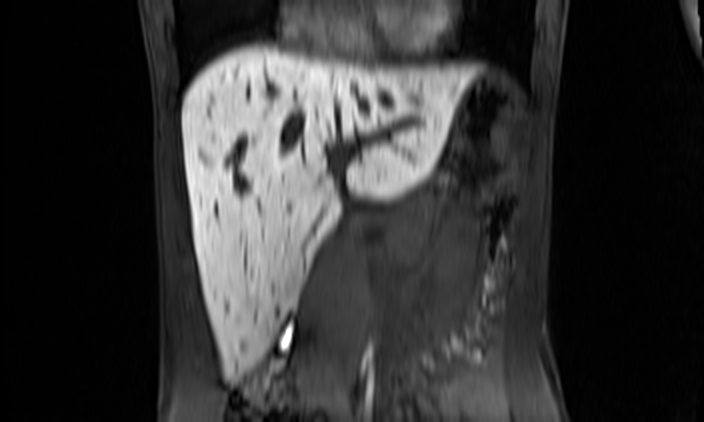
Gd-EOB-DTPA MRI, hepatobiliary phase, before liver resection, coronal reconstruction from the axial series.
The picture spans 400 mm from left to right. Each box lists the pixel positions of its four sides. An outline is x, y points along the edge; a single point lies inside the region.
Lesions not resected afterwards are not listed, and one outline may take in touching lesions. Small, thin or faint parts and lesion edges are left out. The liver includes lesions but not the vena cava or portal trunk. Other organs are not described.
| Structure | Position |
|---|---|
| liver | outline (249, 42) (328, 53) (343, 63) (480, 58) (483, 72) (461, 96) (441, 156) (420, 189) (399, 199) (354, 199) (346, 174) (337, 175) (341, 214) (297, 291) (303, 299) (295, 320) (279, 328) (268, 358) (225, 384) (194, 246) (180, 106) (182, 91) (202, 69) |
No lesion that was later resected is cut by this slice.